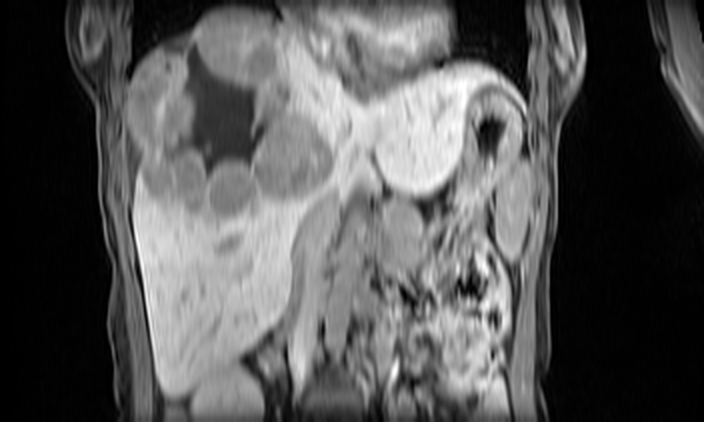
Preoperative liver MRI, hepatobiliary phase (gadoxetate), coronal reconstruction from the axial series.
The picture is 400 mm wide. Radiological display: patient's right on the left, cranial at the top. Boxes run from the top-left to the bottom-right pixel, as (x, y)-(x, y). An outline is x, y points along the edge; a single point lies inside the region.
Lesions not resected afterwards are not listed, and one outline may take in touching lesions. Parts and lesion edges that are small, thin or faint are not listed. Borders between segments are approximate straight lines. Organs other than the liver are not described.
{"segment I (caudate lobe)": "(357, 170)", "segment II (left lateral section, superior)": "(418, 131)", "segment V (right anterior section, inferior)": "(235, 283)", "segment VI (right posterior section, inferior)": "(160, 254)", "segment VII (right posterior section, superior)": "(156, 143)", "segment VIII (right anterior section, superior)": "(264, 125)", "hepatic lesion": "(124, 5)-(337, 220); in segment VIII, partly also segment VII; measuring 135 mm on this slice; hypointense to the surrounding liver"}